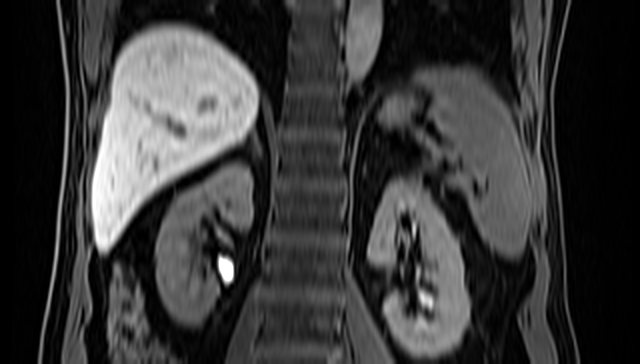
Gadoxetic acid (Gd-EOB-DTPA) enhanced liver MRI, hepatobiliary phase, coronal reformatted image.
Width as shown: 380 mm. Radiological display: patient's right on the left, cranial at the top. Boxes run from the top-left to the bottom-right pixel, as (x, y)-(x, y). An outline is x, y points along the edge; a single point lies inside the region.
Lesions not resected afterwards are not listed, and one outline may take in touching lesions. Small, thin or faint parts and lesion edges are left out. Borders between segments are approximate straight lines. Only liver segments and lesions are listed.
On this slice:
- Segment VI: (134, 163)
- Segment VII: (171, 75)
No lesion that was later resected is cut by this slice.